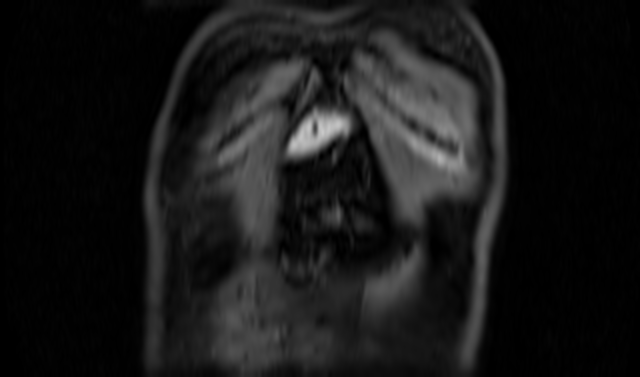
Liver MRI in the hepatobiliary phase after gadoxetic acid, coronal reformatted image.
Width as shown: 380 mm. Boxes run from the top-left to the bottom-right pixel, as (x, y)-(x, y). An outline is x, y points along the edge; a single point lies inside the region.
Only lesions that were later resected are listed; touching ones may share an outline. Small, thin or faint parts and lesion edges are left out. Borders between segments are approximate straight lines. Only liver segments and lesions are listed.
Segment II occupies (300, 106)-(351, 123). Segment III is seen at outline (299, 123) (352, 123) (353, 128) (347, 129) (345, 134) (337, 134) (331, 145) (325, 146) (316, 158) (299, 158) (296, 164) (291, 164) (288, 158) (281, 158) (280, 154) (288, 145) (288, 136) (298, 128).